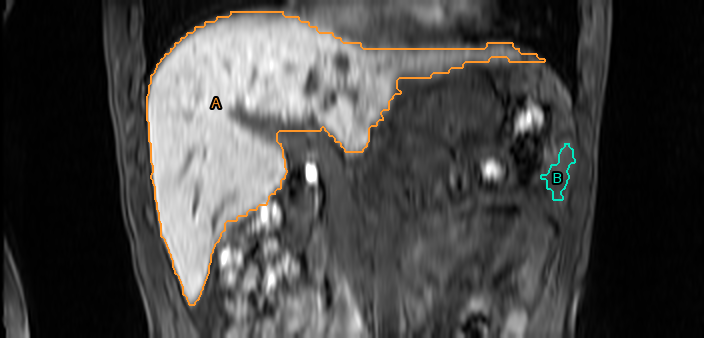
Hepatobiliary-phase MRI of the liver with Gd-EOB-DTPA, coronal reformat, with lettered outlines.
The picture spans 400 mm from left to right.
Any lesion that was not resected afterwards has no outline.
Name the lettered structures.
A: liver
B: spleen